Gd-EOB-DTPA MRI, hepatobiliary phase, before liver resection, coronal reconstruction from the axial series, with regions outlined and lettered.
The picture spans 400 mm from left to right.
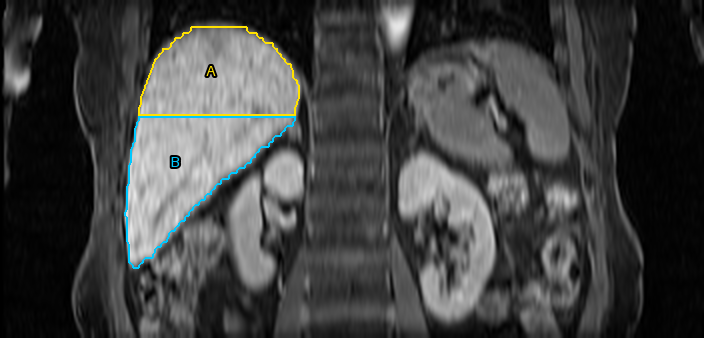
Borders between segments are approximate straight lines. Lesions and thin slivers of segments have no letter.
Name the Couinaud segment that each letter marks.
A: Couinaud segment VII
B: Couinaud segment VI